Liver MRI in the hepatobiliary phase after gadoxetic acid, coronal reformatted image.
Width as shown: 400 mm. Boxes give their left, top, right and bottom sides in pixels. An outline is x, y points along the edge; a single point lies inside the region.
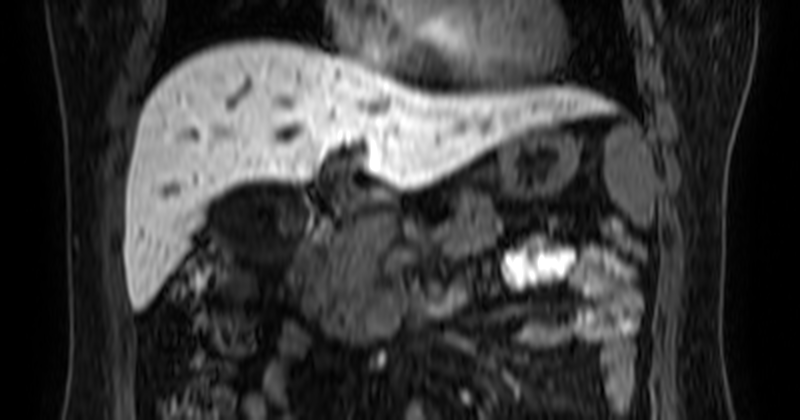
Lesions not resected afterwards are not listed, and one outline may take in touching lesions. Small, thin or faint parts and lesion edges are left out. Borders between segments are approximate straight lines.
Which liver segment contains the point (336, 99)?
Segment IV.
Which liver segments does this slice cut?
Segments II, III, IV, V and VIII.
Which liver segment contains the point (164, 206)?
Segment V.